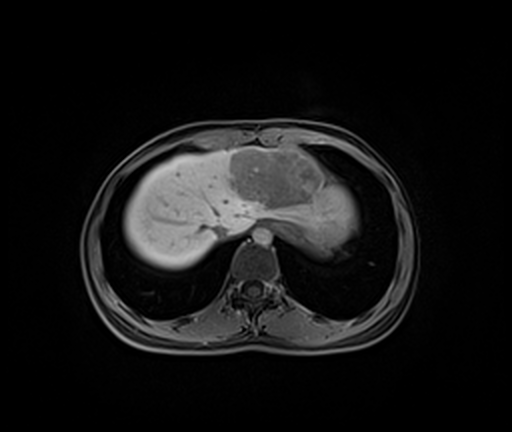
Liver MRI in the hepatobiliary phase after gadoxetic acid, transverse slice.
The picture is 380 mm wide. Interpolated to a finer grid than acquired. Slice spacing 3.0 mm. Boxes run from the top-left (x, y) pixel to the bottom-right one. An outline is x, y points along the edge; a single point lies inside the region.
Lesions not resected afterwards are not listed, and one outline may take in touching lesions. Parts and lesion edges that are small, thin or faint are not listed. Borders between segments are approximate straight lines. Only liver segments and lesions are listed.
Segment I is seen at (234, 224). Segment II lies at (281, 183). Segment IV is seen at (217, 175). Segment VII lies at (173, 248). Segment VIII lies at (167, 199). The lesion occupies (230, 148) to (321, 207), in segment II, measuring 70 mm on this slice, hypointense to the surrounding liver.